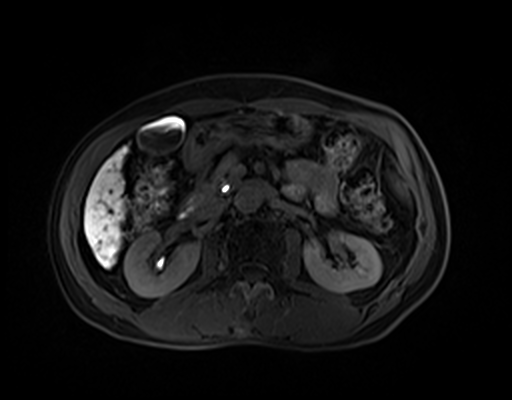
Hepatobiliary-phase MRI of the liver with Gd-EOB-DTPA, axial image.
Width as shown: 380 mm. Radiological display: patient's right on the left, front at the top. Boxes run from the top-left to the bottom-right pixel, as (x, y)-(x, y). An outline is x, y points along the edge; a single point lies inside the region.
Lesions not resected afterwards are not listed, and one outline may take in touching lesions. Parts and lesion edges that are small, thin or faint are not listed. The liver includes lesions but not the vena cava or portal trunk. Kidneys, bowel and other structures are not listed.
Liver: outline (122, 148) (125, 148) (125, 153) (119, 166) (119, 175) (123, 180) (119, 208) (121, 219) (117, 224) (119, 243) (113, 254) (113, 263) (109, 267) (104, 267) (98, 261) (84, 231) (86, 198) (98, 170) (108, 158). The right paraspinal muscle group (erector spinae) lies at outline (204, 292) (215, 292) (226, 298) (232, 292) (239, 292) (245, 300) (241, 323) (227, 333) (176, 337) (148, 327) (142, 319) (144, 312) (161, 310). Left paraspinal muscle group (erector spinae): outline (266, 294) (277, 298) (282, 306) (290, 294) (309, 296) (320, 302) (355, 306) (359, 310) (359, 319) (351, 331) (336, 333) (325, 339) (272, 337) (262, 333) (258, 327) (258, 304).